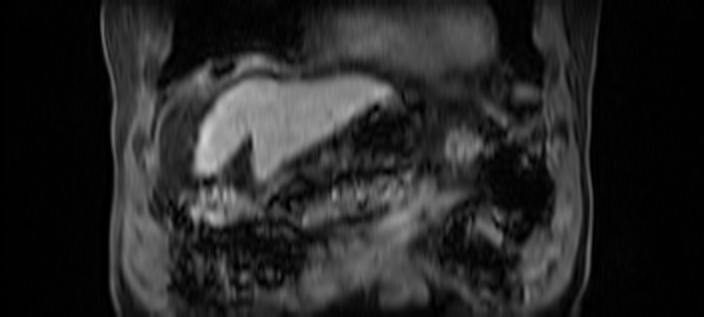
Preoperative liver MRI, hepatobiliary phase (gadoxetate), coronal reformat.
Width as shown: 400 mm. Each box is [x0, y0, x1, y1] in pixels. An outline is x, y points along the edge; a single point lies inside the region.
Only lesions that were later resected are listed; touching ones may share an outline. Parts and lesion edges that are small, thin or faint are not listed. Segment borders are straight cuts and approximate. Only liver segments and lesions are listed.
Segment II is seen at (347, 92). Segment III: (296, 130). Segment IV is seen at (248, 107).
No lesion that was later resected is cut by this slice.